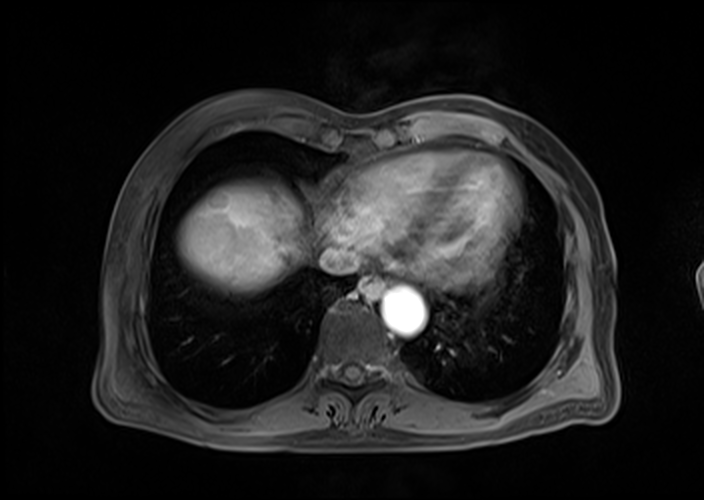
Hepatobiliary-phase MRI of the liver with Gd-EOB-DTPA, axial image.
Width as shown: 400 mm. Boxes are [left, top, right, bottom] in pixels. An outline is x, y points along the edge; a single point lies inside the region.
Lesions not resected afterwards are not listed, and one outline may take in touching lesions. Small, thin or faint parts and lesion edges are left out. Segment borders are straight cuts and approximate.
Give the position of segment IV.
Outline 240,178 257,178 287,188 301,204 307,229.
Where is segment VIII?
Outline 236,178 307,230 307,249 297,267 277,283 251,295 226,293 198,279 182,263 176,245 178,230 190,208 220,184.
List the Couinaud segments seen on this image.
Segments IV and VIII.
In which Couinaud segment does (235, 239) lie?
Segment VIII.